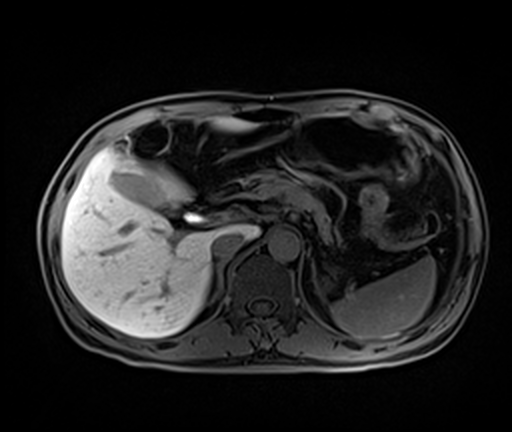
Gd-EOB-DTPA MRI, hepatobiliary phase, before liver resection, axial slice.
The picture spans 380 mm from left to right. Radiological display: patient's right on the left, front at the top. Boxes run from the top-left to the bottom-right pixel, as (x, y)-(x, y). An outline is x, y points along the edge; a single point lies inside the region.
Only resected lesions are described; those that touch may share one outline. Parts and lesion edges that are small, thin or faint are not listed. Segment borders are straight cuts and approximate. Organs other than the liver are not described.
{"S1": "outline (234, 224) (253, 224) (259, 228) (259, 235) (253, 239) (246, 239) (239, 233) (222, 233) (221, 235) (216, 233) (218, 230)", "S3": "outline (216, 118) (237, 118) (238, 120) (251, 122) (252, 124) (255, 124) (255, 127) (252, 127) (251, 129) (244, 129) (243, 131) (222, 129) (216, 125) (216, 122) (214, 121)", "S4": "outline (104, 150) (113, 150) (120, 158) (125, 160) (125, 163) (119, 167) (116, 167) (111, 173) (108, 173) (99, 167) (94, 167) (90, 162) (94, 159) (96, 154) (99, 154) and point (170, 189)", "S5": "outline (90, 164) (109, 174) (109, 183) (116, 192) (163, 216) (171, 226) (171, 235) (167, 241) (172, 246) (194, 232) (215, 232) (217, 237) (211, 242) (209, 251) (68, 281) (62, 263) (62, 226) (66, 208)", "S6": "outline (206, 252) (209, 252) (209, 279) (203, 301) (189, 323) (169, 335) (140, 337) (112, 327) (88, 311) (68, 285) (68, 282) (84, 278)"}
No lesion that was later resected is cut by this slice.